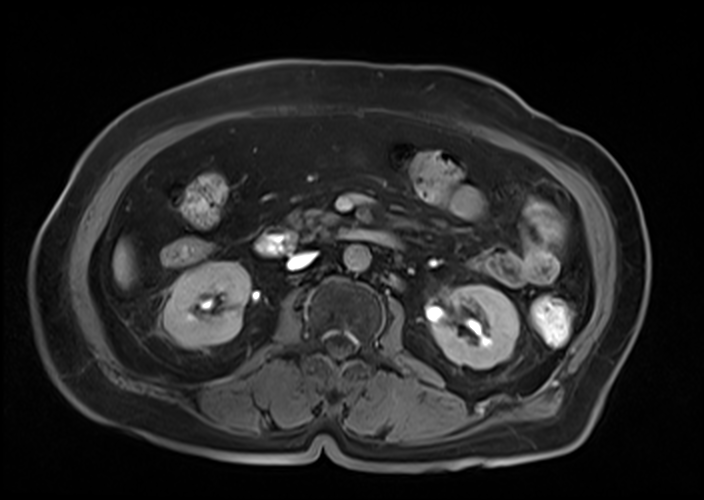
Gd-EOB-DTPA MRI, hepatobiliary phase, before liver resection, transverse slice.
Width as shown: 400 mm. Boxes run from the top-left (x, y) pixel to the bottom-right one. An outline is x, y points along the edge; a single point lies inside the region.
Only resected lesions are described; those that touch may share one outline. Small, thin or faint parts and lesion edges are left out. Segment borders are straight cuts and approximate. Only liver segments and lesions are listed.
Segment VI lies at outline 114,258 129,258 131,279 127,282 127,287 118,287 114,277.